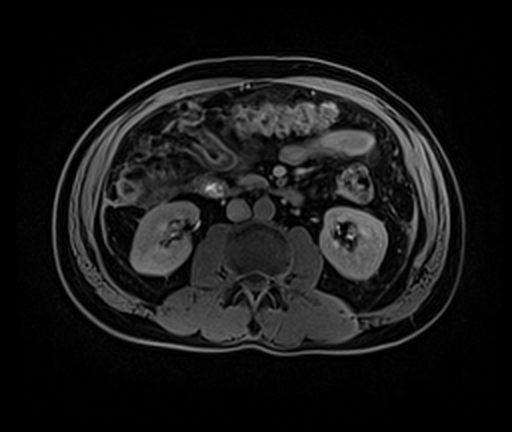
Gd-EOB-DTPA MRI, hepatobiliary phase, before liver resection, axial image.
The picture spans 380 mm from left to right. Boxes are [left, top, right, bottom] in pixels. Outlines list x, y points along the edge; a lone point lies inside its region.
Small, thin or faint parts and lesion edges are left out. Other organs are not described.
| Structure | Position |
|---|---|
| right back muscle group (paraspinal) | [156, 294, 249, 341] |
| left back muscle group (paraspinal) | [262, 298, 357, 345] |